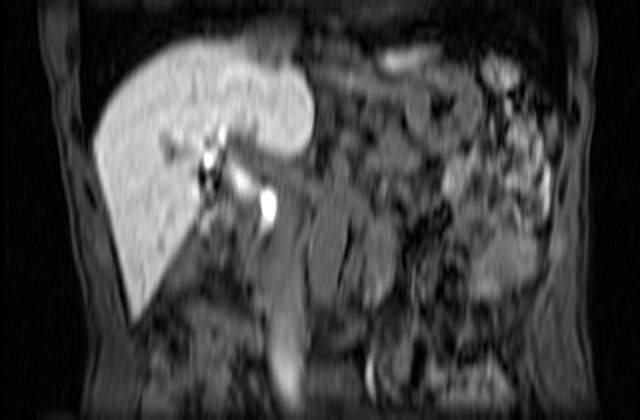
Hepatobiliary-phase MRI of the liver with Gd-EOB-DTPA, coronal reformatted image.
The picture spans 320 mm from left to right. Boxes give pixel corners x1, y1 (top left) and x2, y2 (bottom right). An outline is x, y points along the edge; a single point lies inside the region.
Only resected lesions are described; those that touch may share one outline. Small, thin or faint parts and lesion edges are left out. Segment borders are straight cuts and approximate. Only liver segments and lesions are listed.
{"segment 1": "outline 281,63 292,63 295,70 301,71 313,99 311,138 304,153 291,153 288,160 283,160 280,153 265,153 252,131 264,78 269,70 278,70", "segment 2": "outline 387,49 436,49 437,54 429,55 426,62 413,62 406,76 385,76 382,64", "segment 5": "outline 94,140 249,140 251,148 250,153 205,153 197,162 193,173 199,194 209,201 201,204 133,327", "segment 8": "outline 177,42 240,42 251,61 267,71 251,120 253,138 94,139 114,92 143,63 150,63 163,49 174,49"}
No resected lesion lies on this slice.